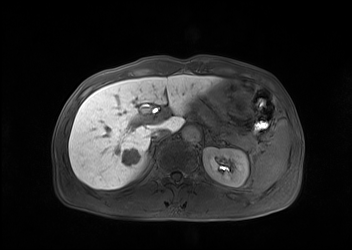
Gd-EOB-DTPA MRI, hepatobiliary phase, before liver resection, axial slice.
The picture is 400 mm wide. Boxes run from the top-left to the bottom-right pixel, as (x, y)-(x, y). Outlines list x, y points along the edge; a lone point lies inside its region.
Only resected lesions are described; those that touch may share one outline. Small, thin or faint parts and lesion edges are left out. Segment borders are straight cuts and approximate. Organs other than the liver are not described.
{"segment I": "outline (172, 116) (181, 116) (185, 120) (185, 122) (176, 131) (172, 133) (168, 129) (150, 130) (146, 127) (147, 125) (160, 124)", "segment III": "outline (186, 74) (209, 75) (225, 79) (217, 82) (208, 92) (200, 95) (186, 113) (183, 115) (175, 115) (169, 107) (167, 78)", "segment IV": "outline (142, 77) (166, 78) (166, 87) (164, 89) (164, 95) (166, 97) (165, 104) (144, 101) (136, 103) (133, 106) (110, 84) (122, 80)", "segment VII": "outline (74, 119) (129, 138) (148, 141) (147, 147) (143, 153) (141, 168) (125, 185) (113, 189) (95, 189) (78, 178) (72, 169) (68, 152) (68, 142)", "segment VIII": "outline (107, 84) (109, 84) (128, 104) (137, 110) (139, 121) (142, 125) (146, 125) (145, 127) (151, 131) (149, 140) (129, 137) (100, 126) (95, 126) (75, 119) (75, 115) (84, 100) (98, 88)", "hepatic lesion": "outline (133, 147) (139, 153) (140, 159) (137, 163) (131, 166) (125, 166) (121, 162) (121, 155) (125, 149); lying in segment VII; longest diameter 24 mm here; hypointense relative to the liver"}